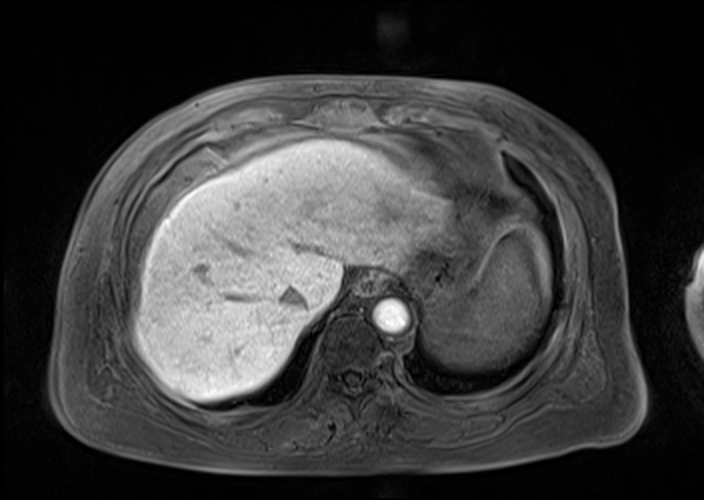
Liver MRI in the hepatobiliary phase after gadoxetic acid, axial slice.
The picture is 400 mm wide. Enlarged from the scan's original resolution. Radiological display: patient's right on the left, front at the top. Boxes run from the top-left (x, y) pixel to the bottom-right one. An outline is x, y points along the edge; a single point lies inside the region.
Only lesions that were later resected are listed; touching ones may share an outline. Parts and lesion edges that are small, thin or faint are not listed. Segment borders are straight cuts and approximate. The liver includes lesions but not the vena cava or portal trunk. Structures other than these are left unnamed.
{"liver": "(136, 138) to (449, 401)", "spleen": "(434, 246) to (535, 361)"}
No resected lesion lies on this slice.